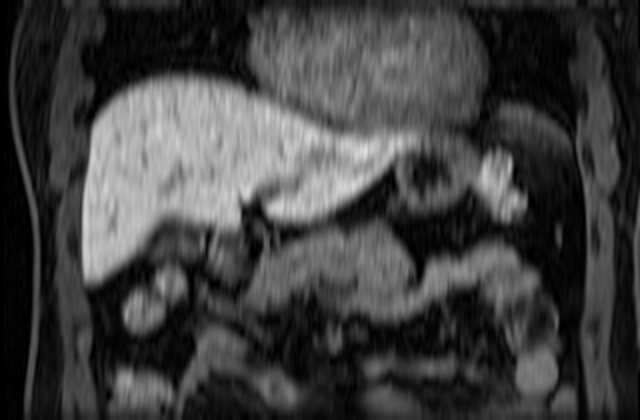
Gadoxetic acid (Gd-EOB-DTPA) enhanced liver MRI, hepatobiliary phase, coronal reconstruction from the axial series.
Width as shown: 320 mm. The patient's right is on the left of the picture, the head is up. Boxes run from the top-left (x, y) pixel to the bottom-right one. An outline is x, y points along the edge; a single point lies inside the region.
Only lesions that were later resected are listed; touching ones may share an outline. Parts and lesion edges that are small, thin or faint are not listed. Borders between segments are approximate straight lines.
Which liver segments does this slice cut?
Segments II, III, IV, V and VIII.
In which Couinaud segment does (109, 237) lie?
Segment V (right anterior section, inferior).